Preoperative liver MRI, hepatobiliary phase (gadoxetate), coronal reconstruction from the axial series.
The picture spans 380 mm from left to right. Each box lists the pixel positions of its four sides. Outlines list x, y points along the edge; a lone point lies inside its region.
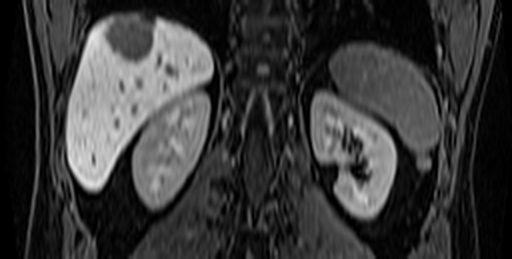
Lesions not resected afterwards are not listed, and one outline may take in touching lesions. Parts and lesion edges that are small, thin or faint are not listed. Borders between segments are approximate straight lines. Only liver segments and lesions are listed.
Segment VI is seen at outline (77, 77) (209, 79) (196, 88) (175, 96) (157, 112) (151, 112) (131, 134) (127, 144) (119, 150) (99, 189) (86, 189) (78, 180) (68, 160) (66, 140) (68, 106). Segment VII occupies outline (115, 12) (146, 12) (148, 16) (158, 16) (160, 20) (182, 24) (207, 45) (213, 61) (211, 75) (78, 76) (86, 41) (94, 25) (105, 20) (107, 16) (113, 16). The lesion lies at outline (115, 12) (146, 12) (148, 16) (155, 17) (157, 27) (149, 49) (151, 55) (144, 64) (127, 64) (125, 60) (120, 59) (119, 52) (113, 52) (108, 47) (104, 29) (114, 19), located in segment VII, 44 mm across on this slice, darker than the surrounding parenchyma.